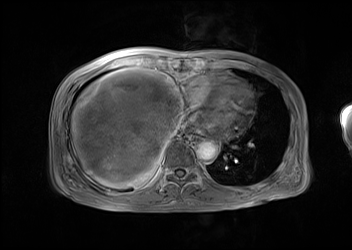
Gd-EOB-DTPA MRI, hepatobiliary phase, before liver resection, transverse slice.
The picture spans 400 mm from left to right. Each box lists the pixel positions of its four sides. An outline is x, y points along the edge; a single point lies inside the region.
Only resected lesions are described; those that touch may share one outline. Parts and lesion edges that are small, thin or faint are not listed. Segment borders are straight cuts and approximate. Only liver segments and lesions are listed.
Couinaud segment IV is seen at (163, 86). Couinaud segment VII: (121, 169). Couinaud segment VIII lies at (119, 111). The hepatic lesion lies at left=75, top=70, right=178, bottom=182, lying in Couinaud segment VIII, extending into Couinaud segment VII, longest diameter 140 mm here, hypointense to the surrounding liver.